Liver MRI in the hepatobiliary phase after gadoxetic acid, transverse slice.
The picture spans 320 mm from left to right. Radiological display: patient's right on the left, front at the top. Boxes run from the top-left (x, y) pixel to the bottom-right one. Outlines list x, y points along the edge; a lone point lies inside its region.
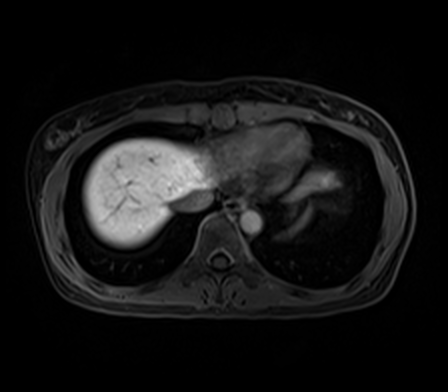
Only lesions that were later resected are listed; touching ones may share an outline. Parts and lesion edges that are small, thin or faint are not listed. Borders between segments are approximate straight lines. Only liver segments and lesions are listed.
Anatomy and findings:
- Segment II (left lateral section, superior): (315, 180)
- Segment IV (left medial section): outline 156,140 169,142 174,146 191,150 194,154 197,154 203,160 203,165 205,166 207,185 194,187 192,182 188,179 188,176 156,143
- Segment VII (right posterior section, superior): outline 86,200 167,204 169,213 145,239 126,245 114,243 96,231 90,221
- Segment VIII (right anterior section, superior): outline 128,140 155,140 187,176 193,187 169,203 86,199 86,180 94,162 108,148